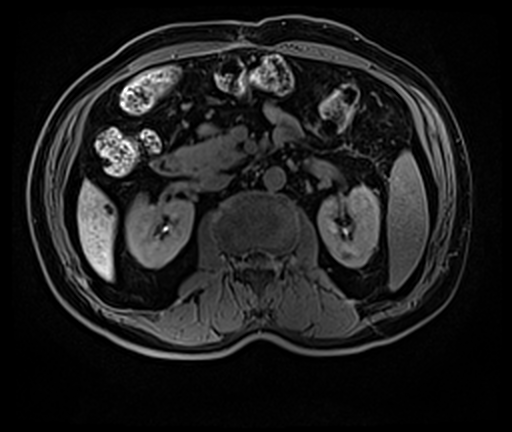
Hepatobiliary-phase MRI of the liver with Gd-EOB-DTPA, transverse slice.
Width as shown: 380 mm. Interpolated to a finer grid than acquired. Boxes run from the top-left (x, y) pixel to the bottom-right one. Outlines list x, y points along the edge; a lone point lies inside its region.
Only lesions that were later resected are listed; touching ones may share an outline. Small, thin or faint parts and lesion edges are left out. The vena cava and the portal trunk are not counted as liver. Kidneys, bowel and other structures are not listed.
Anatomy and findings:
- Liver: (78, 182) to (115, 279)
- Spleen: (388, 152) to (429, 291)
- Right paraspinal muscle group: (154, 278) to (253, 339)
- Left paraspinal muscle group: (264, 274) to (357, 335)